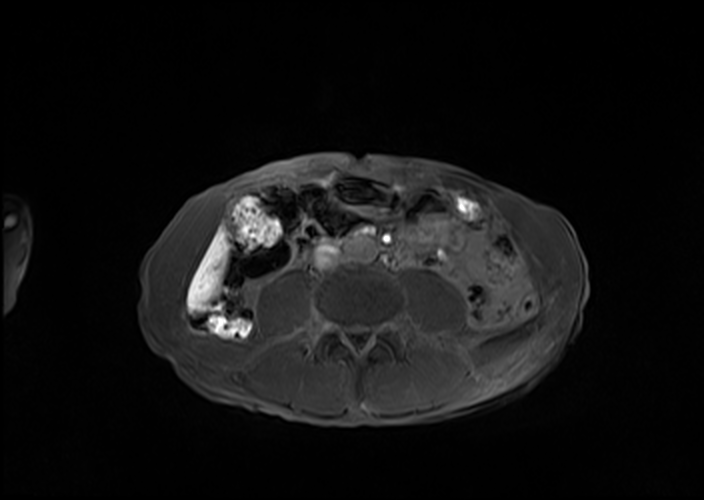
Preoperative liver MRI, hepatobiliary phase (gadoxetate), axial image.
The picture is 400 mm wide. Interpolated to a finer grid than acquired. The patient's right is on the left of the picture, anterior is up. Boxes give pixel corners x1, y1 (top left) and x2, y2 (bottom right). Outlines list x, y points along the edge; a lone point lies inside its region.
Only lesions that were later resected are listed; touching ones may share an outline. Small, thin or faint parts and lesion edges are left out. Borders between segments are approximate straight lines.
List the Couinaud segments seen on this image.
Segment VI.
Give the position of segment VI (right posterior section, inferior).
x1=188 y1=250 x2=223 y2=309.